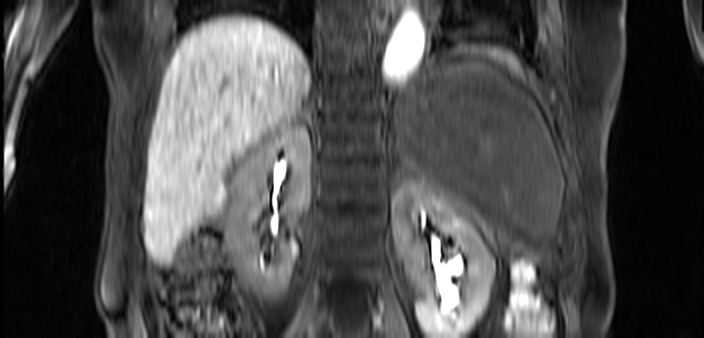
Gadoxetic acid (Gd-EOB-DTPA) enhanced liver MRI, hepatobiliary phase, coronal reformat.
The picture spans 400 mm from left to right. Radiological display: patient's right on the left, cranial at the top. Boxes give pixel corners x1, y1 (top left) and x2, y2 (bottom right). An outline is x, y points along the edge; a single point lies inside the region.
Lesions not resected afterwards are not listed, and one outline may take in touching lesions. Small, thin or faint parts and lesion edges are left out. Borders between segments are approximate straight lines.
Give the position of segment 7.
Outline 219,16 254,16 289,38 307,70 307,93 299,109 293,110 278,126 152,126 172,54 183,37 188,37 203,21 216,21.
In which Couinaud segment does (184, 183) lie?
Segment 6.
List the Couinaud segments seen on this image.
Segments 6 and 7.
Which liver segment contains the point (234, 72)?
Segment 7.